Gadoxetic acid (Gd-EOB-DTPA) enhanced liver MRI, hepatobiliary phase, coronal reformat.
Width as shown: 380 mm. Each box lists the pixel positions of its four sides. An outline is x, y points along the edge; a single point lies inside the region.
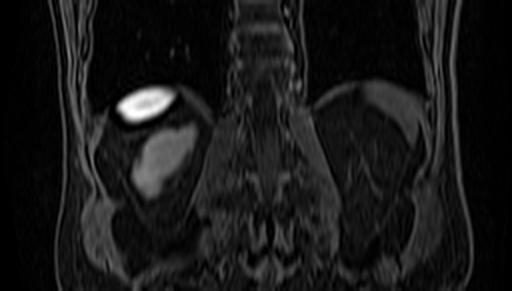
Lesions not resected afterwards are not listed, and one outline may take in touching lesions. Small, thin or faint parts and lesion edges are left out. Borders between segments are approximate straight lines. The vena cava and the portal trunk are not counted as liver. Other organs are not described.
The liver is seen at left=120, top=89, right=169, bottom=120. The spleen is seen at outline (373, 85) (379, 89) (396, 89) (409, 98) (417, 114) (413, 136) (408, 136) (404, 126) (392, 112) (386, 108) (379, 108) (370, 99) (368, 94).